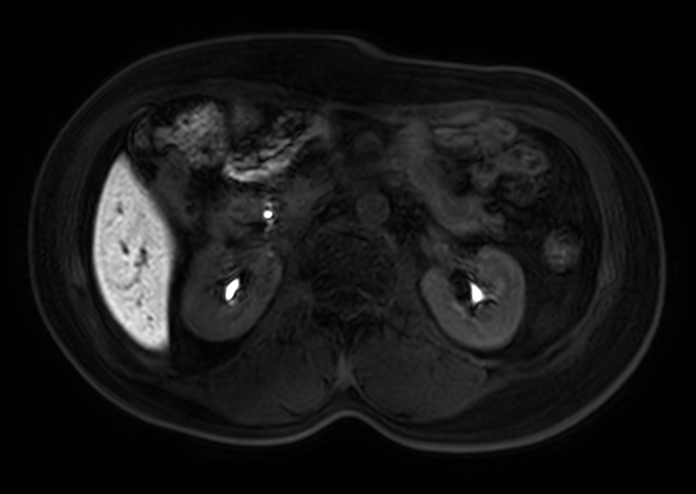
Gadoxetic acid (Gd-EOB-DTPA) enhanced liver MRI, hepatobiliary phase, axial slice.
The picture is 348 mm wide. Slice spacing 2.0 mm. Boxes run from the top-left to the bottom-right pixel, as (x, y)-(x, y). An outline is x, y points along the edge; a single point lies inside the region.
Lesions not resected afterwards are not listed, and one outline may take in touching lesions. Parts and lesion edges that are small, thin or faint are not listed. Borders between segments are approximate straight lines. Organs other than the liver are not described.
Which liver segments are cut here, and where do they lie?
Segment V is seen at outline (128, 150) (131, 175) (171, 230) (175, 267) (98, 287) (96, 210) (112, 166). Segment VI is seen at outline (170, 268) (173, 268) (173, 273) (167, 282) (169, 287) (165, 298) (167, 349) (144, 349) (124, 333) (118, 320) (102, 303) (98, 288).